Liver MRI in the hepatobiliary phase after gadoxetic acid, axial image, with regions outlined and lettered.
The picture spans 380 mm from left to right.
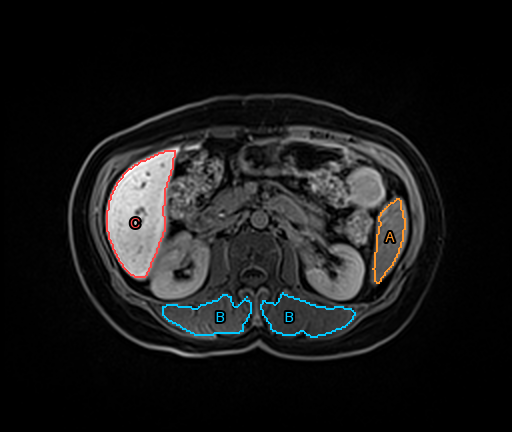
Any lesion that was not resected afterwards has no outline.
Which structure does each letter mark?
A: spleen
B: paraspinal muscle group
C: liver